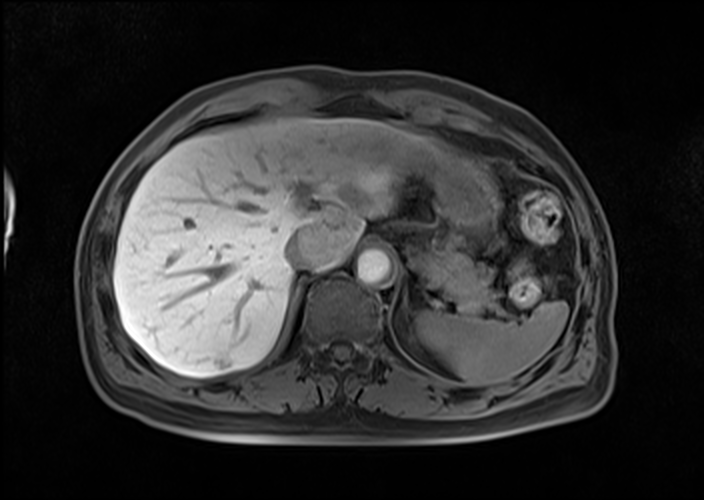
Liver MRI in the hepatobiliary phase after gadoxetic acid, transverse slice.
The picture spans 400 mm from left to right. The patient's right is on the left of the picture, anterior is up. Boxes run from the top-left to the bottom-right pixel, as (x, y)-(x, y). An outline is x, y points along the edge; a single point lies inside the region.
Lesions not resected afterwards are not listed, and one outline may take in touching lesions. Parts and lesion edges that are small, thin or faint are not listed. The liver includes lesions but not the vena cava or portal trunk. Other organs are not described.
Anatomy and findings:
- Liver: (114, 118)-(425, 377)
- Spleen: (442, 302)-(567, 383)
- Lesion: outline (348, 178) (356, 188) (373, 198) (373, 205) (359, 220) (359, 233) (351, 249) (329, 267) (314, 269) (300, 253) (298, 234) (294, 230) (316, 212) (323, 212) (328, 202) (336, 199) (338, 190); measuring 55 mm on this slice